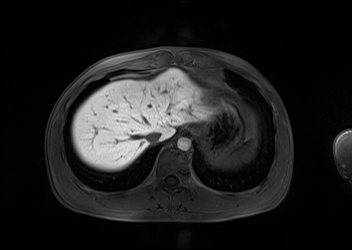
Gd-EOB-DTPA MRI, hepatobiliary phase, before liver resection: 6 axial images, cranial to caudal.
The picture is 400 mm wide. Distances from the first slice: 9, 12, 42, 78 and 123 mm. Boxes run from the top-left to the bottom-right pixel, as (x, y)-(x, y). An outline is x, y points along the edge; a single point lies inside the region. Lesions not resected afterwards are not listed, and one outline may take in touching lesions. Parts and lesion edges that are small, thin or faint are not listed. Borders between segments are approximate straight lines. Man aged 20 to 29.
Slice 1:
Shows Couinaud segments I, II, IV, VII and VIII. Hepatic lesion at (200, 88)-(224, 106), in Couinaud segment II, measuring 29 mm on this slice, hypointense to the surrounding liver.
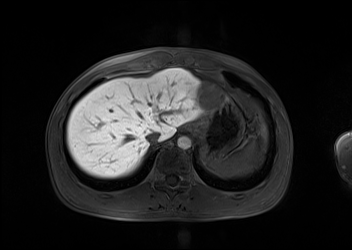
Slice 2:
Shows Couinaud segments I, II, IV, VII and VIII. Hepatic lesion at (196, 81)-(224, 109), lying in Couinaud segment II, longest diameter 35 mm here, hypointense to the surrounding liver.
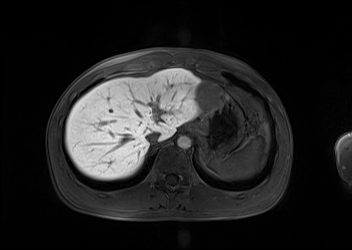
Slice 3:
Shows Couinaud segments I, II, IV, VII and VIII. Hepatic lesion at (194, 80)-(223, 111), lying in Couinaud segment II, measuring 37 mm on this slice, hypointense relative to the liver.
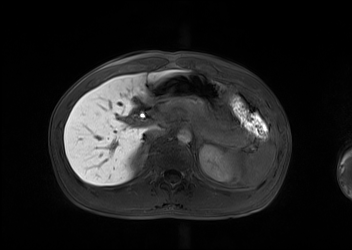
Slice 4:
Shows Couinaud segments III, IV, VII and VIII.
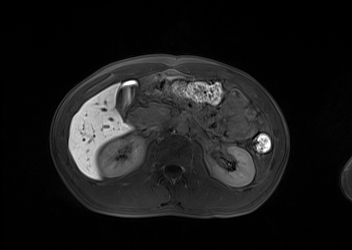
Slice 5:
Shows Couinaud segments IV, V and VI.
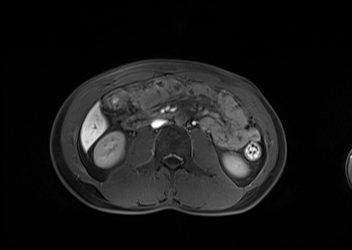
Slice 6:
Shows the liver.
Overall: hepatic lesion in Couinaud segment II with extension into Couinaud segment III, up to 37 mm across; later resected. Pathology after resection: hepatocellular carcinoma.